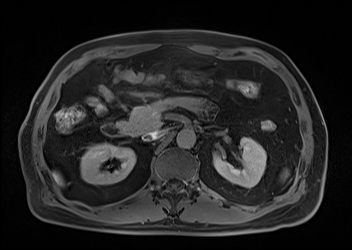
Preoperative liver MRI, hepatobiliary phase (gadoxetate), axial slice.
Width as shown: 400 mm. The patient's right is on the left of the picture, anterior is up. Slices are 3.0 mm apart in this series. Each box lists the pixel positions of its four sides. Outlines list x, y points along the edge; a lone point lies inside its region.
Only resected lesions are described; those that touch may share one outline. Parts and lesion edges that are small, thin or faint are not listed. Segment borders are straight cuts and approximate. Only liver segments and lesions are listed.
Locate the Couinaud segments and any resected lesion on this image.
Couinaud segment VI is seen at outline (55, 171) (57, 171) (59, 173) (59, 174) (62, 179) (62, 181) (63, 182) (63, 185) (62, 186) (62, 187) (60, 187) (54, 180) (53, 173).
No resected lesion lies on this slice.